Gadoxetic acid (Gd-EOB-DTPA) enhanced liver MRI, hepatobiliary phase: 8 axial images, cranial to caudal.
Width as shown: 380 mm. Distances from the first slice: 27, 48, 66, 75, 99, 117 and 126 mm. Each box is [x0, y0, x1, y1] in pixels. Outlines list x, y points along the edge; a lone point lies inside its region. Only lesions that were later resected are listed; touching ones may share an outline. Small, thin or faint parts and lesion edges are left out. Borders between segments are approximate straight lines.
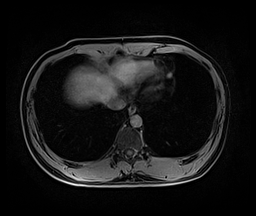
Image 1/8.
Seen here: segments II, IV and VIII.
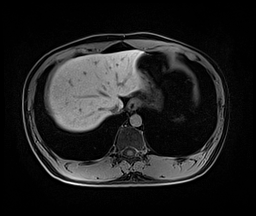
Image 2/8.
Seen here: segments I, II, IV, VII and VIII.
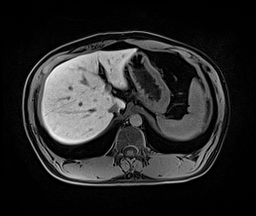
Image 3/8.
Seen here: segments I, III, IV, VII and VIII.
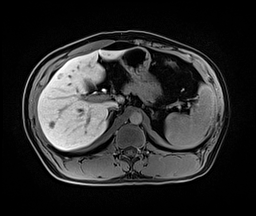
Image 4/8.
Seen here: segments I, III, IV, V and VI. Hepatic lesion 1 at [57, 73, 62, 78], lying in segment V, measuring 11 mm on this slice. Hepatic lesion 2 at [49, 121, 54, 128], in segment VI, 12 mm across on this slice, hypointense to the surrounding liver.
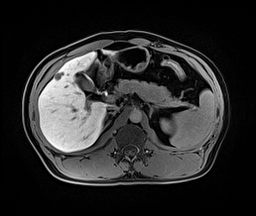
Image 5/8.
Seen here: segments III, IV, V and VI. Hepatic lesion 1 at [55, 72, 63, 80], lying in segment V, 17 mm across on this slice, darker than the surrounding parenchyma.
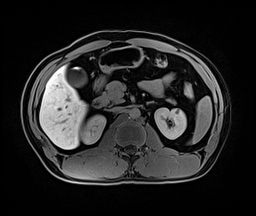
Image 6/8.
Seen here: segments V and VI.
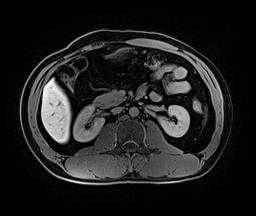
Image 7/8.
Seen here: segments V and VI.
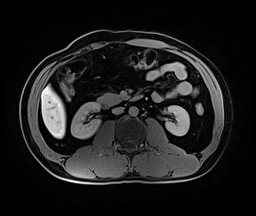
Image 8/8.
Seen here: the liver.
Summary: hepatic lesion 1 in segment V, up to 17 mm across; hepatic lesion 2 in segment VI, up to 12 mm across; later resected.